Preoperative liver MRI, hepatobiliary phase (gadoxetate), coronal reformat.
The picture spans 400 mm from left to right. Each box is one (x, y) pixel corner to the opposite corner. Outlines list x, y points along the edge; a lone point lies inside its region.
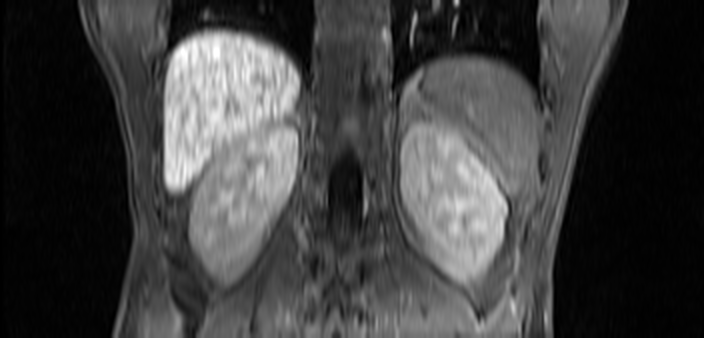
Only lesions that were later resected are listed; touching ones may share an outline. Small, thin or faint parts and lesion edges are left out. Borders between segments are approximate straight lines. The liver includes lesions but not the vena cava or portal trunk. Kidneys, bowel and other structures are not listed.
The liver is seen at (164, 32) to (299, 189). The spleen lies at (422, 58) to (535, 179).
This slice passes through no resected lesion.